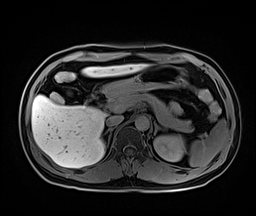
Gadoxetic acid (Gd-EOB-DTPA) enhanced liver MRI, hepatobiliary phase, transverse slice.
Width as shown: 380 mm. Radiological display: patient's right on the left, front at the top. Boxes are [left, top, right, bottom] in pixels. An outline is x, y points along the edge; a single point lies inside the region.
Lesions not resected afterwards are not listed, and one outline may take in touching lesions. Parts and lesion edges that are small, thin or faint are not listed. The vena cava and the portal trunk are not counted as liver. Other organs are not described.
{"liver": "[32, 96, 105, 167] and [80, 64, 157, 78]", "spleen": "outline 222,120 225,121 225,136 221,146 206,162 196,166 191,165 189,162 191,146 192,146 196,141 206,138 218,123"}
This slice passes through no resected lesion.